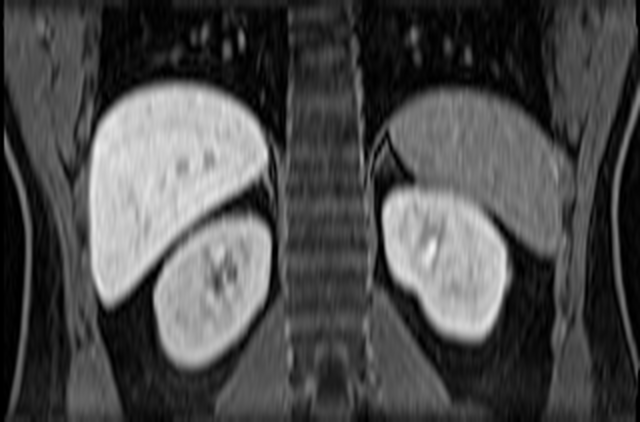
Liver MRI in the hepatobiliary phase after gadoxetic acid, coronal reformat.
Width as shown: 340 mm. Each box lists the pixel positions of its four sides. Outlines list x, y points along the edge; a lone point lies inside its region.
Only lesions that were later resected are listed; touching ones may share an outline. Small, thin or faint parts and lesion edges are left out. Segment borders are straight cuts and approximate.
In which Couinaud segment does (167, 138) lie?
Segment VII.
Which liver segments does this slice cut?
Segments VI and VII.
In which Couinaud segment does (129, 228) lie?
Segment VI.
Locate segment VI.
Outline (90, 191) (230, 191) (231, 196) (213, 203) (210, 210) (203, 210) (200, 217) (179, 230) (124, 296) (119, 296) (116, 302) (103, 302) (92, 268).
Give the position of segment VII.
Outline (145, 86) (208, 86) (211, 92) (222, 92) (225, 99) (234, 99) (259, 126) (265, 146) (267, 156) (257, 176) (249, 177) (240, 190) (232, 191) (90, 190) (98, 126) (121, 99) (128, 99) (131, 92) (142, 92).